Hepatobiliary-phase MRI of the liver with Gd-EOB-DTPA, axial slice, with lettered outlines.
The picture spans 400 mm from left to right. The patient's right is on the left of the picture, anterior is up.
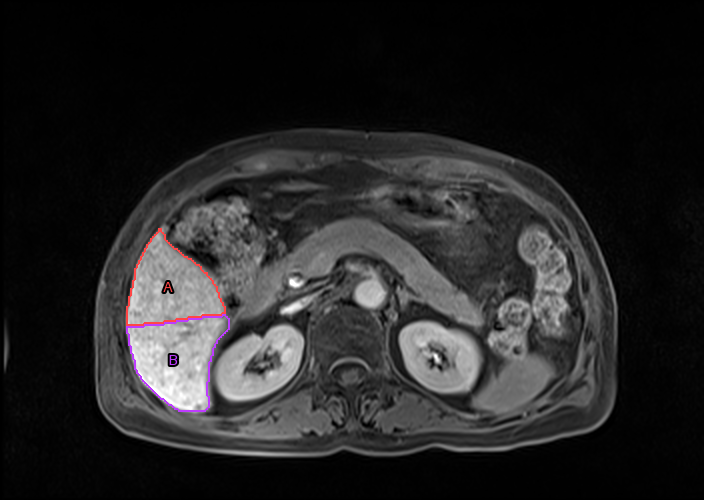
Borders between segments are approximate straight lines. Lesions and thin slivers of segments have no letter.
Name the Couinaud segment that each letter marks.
A: segment V (right anterior section, inferior)
B: segment VI (right posterior section, inferior)